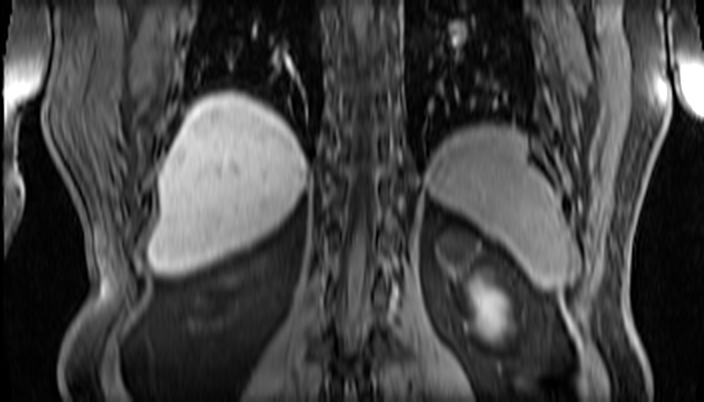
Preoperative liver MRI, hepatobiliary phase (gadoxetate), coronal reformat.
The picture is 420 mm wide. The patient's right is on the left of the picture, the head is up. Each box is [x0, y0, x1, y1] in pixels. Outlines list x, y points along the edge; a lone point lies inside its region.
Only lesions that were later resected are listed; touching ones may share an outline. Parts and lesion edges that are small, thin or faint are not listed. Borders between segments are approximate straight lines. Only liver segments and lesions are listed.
Couinaud segment VI lies at [148, 165, 305, 275]. Couinaud segment VII: [166, 95, 303, 165].
No lesion that was later resected is cut by this slice.